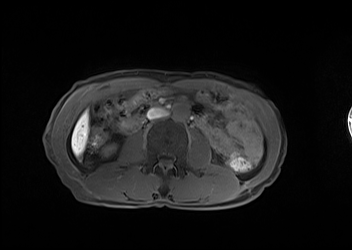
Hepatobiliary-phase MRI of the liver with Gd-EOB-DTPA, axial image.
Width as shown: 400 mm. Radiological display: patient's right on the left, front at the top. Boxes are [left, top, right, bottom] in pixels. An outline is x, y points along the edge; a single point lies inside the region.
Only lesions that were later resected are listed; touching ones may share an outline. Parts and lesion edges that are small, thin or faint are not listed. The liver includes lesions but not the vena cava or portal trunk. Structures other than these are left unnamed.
Liver: outline 87,106 88,106 88,126 89,127 89,133 87,137 87,142 84,150 80,154 79,154 78,156 75,156 75,154 73,152 73,149 71,146 73,130 75,127 75,124 77,120 83,113. The right paraspinal muscle group (erector spinae) is seen at outline 133,169 143,174 157,174 158,182 150,197 132,198 127,195 125,199 116,199 100,193 91,186 91,179 93,177. The left paraspinal muscle group (erector spinae) lies at outline 206,173 225,173 229,175 237,183 236,190 228,198 222,201 208,201 200,198 194,201 183,201 174,197 172,189 168,185 170,177 175,175 178,177 195,176 200,178.
No lesion that was later resected is cut by this slice.